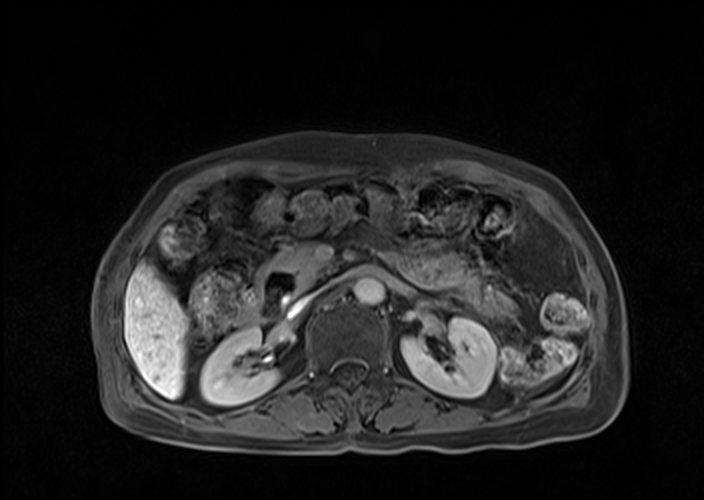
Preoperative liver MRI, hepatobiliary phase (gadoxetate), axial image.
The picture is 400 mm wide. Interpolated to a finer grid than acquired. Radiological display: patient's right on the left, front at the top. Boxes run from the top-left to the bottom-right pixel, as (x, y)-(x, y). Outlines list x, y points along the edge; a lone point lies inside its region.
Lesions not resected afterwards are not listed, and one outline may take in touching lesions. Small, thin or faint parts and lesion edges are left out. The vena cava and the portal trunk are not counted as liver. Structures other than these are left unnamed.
Findings:
- Liver: (124, 262)-(187, 399)
- Right back muscle group (paraspinal): (226, 396)-(345, 437)
- Left back muscle group (paraspinal): (362, 392)-(481, 433)
No lesion that was later resected is cut by this slice.